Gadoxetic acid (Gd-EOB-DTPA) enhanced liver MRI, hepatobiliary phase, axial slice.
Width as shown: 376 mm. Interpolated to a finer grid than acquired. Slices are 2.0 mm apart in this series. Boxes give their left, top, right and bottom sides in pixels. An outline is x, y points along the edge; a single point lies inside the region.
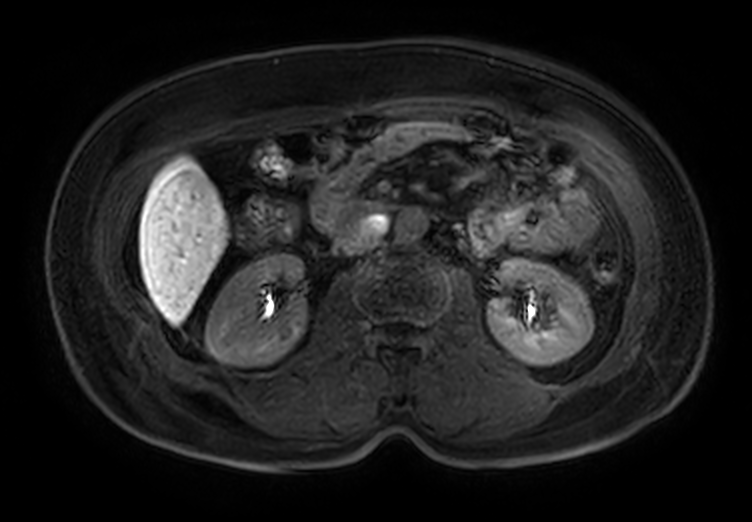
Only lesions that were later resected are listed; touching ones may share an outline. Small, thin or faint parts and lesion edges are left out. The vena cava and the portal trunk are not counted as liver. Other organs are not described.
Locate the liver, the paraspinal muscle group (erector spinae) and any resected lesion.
Liver: outline (178, 160) (193, 162) (213, 186) (223, 210) (225, 237) (189, 311) (179, 323) (172, 323) (156, 305) (144, 279) (140, 224) (154, 180). Right paraspinal muscle group (erector spinae): outline (336, 362) (381, 364) (393, 376) (389, 391) (379, 400) (379, 415) (367, 429) (355, 435) (340, 435) (329, 421) (324, 421) (331, 435) (294, 437) (252, 415) (248, 394) (254, 388) (290, 378) (307, 378) (326, 364). The left paraspinal muscle group (erector spinae) is seen at outline (442, 352) (463, 352) (492, 376) (541, 384) (547, 388) (547, 407) (535, 421) (495, 435) (462, 439) (478, 427) (475, 423) (453, 431) (440, 429) (420, 415) (418, 396) (406, 378) (410, 366) (437, 362).
This slice passes through no resected lesion.